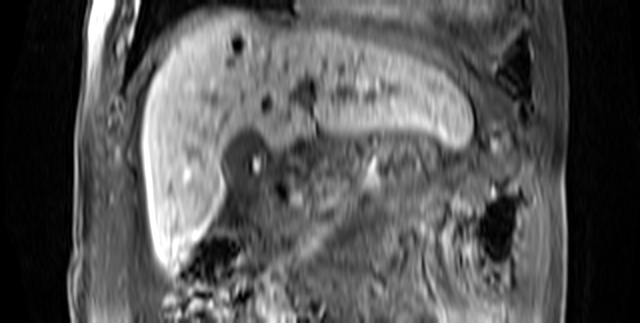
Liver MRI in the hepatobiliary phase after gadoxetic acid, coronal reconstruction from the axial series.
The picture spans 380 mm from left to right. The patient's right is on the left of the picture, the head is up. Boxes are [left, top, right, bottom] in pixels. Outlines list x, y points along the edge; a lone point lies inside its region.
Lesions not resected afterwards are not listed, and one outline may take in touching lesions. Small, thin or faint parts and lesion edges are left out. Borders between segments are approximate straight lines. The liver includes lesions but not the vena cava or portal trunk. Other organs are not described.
Findings:
- Liver: outline 197,10 246,10 277,30 348,30 356,40 410,50 443,71 467,102 465,145 398,125 350,135 323,130 314,114 320,87 309,75 289,99 307,112 311,129 287,145 270,145 252,125 229,137 219,162 217,210 177,271 169,272 150,225 144,112 156,71 182,21
This slice passes through no resected lesion.